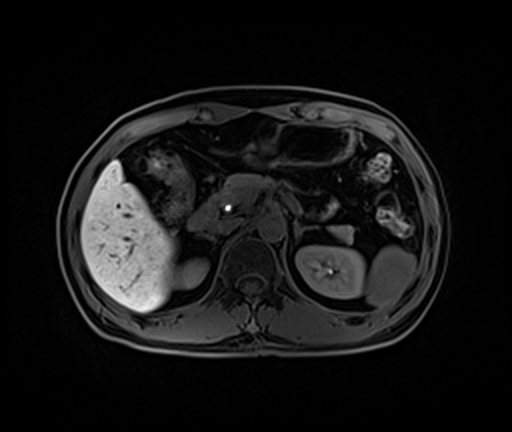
Gadoxetic acid (Gd-EOB-DTPA) enhanced liver MRI, hepatobiliary phase, transverse slice.
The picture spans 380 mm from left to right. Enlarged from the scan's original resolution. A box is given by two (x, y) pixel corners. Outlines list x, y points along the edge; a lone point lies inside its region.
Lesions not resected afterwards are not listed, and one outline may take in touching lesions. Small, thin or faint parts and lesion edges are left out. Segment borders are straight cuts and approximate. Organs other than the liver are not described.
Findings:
- Segment V (right anterior section, inferior): (82, 160)-(167, 237)
- Segment VI (right posterior section, inferior): (82, 234)-(171, 313)
No resected lesion lies on this slice.